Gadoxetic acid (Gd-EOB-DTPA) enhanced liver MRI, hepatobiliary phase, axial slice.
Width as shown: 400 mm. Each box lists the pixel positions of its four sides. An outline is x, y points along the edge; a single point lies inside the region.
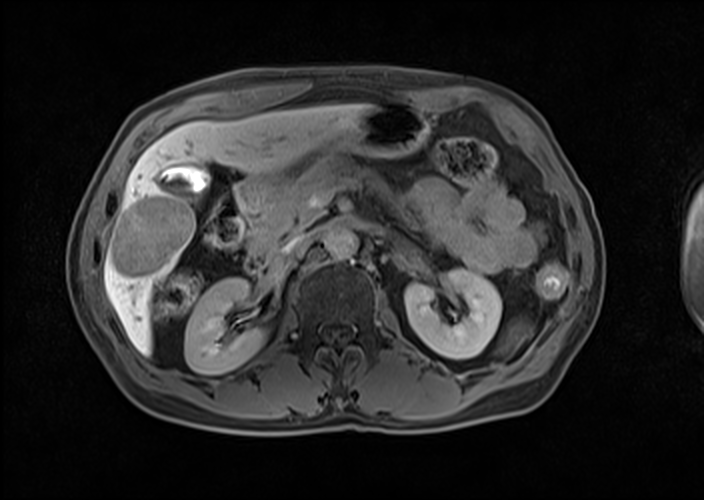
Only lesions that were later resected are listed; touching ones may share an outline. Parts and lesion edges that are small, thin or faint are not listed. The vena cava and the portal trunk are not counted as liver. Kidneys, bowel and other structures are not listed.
The liver occupies outline (322, 104) (375, 107) (273, 175) (250, 175) (229, 163) (176, 163) (155, 172) (155, 183) (166, 194) (191, 206) (195, 231) (177, 254) (175, 265) (153, 282) (149, 292) (153, 353) (151, 359) (144, 357) (132, 345) (104, 287) (104, 262) (124, 205) (128, 178) (140, 154) (166, 132) (188, 122) (239, 122) (266, 112). The right paraspinal muscle group occupies left=212, top=358, right=327, bottom=417. Left paraspinal muscle group: left=344, top=354, right=459, bottom=417. Hepatic lesion: left=112, top=196, right=195, bottom=277, 56 mm across on this slice, hypointense relative to the liver.